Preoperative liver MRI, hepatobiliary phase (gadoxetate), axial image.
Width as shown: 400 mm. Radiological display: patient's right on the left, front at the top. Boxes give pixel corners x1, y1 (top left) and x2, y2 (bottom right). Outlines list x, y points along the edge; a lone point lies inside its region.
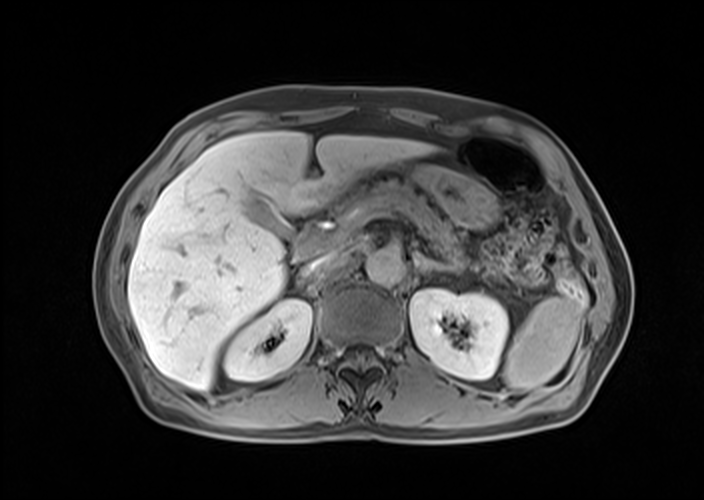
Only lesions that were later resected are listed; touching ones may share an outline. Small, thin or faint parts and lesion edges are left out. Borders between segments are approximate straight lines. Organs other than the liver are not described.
{"segment III": "outline 326,136 399,138 433,144 437,149 423,155 366,167 351,178 343,191 328,199 325,205 320,205 320,180 324,175 324,168 318,159 316,146", "segment IV": "outline 260,132 311,134 303,177 319,180 319,205 315,209 305,215 286,215 259,191 246,191 244,201 194,165 212,146 236,136", "segment V": "outline 190,166 197,166 243,200 245,217 277,238 281,244 281,287 138,325 128,297 128,282 142,226 162,192", "segment VI": "outline 276,290 279,291 273,299 248,315 219,344 207,391 196,391 164,375 150,359 138,326"}
No lesion that was later resected is cut by this slice.